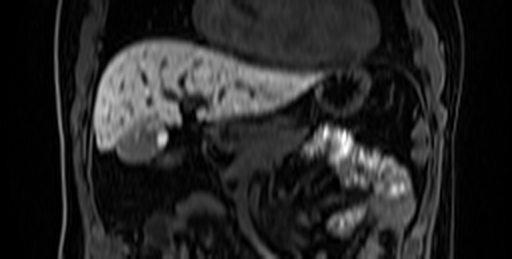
Preoperative liver MRI, hepatobiliary phase (gadoxetate), coronal reformat.
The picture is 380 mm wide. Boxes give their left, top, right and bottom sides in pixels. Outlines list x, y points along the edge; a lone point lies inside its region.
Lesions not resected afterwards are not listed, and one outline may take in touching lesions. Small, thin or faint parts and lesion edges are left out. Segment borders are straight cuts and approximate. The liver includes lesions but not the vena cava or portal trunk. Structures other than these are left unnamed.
Liver: outline (141, 40) (188, 40) (245, 65) (321, 75) (287, 104) (229, 120) (200, 120) (196, 116) (199, 109) (212, 104) (210, 96) (198, 92) (179, 96) (179, 124) (125, 128) (110, 149) (99, 149) (94, 128) (98, 86) (110, 61). The spleen is seen at left=412, top=121, right=429, bottom=165.
This slice passes through no resected lesion.